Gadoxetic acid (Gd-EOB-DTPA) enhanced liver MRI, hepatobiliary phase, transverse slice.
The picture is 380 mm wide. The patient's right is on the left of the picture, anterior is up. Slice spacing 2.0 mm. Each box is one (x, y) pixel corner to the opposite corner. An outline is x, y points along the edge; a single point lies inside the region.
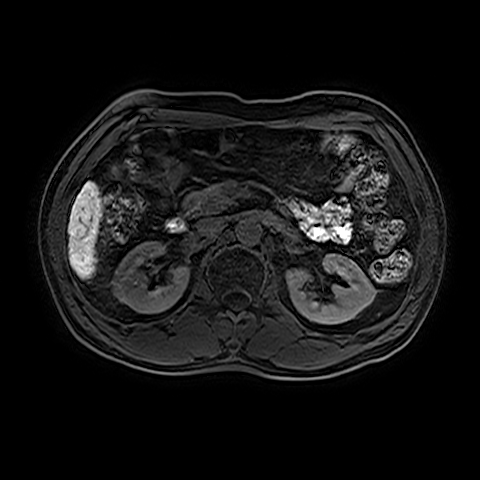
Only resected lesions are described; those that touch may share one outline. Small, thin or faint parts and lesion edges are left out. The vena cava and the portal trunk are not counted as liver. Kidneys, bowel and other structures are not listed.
The liver is seen at (69, 182) to (99, 277). Right paraspinal muscle group: (129, 312) to (230, 359). The left paraspinal muscle group is seen at (238, 315) to (341, 366).
This slice passes through no resected lesion.